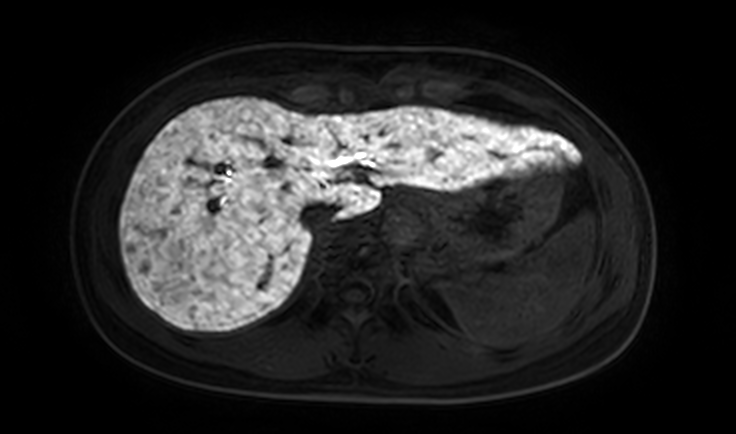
Liver MRI in the hepatobiliary phase after gadoxetic acid, axial image.
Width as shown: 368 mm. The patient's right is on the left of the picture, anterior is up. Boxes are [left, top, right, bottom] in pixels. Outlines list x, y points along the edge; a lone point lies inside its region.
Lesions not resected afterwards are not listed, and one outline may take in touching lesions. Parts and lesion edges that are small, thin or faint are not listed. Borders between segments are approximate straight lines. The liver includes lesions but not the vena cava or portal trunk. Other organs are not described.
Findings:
- Liver: outline 224,100 271,102 302,116 330,118 367,118 400,108 473,114 561,138 579,163 540,163 453,189 380,185 379,203 355,215 335,203 314,203 303,218 311,241 291,295 241,327 194,331 168,323 132,291 122,265 120,210 144,152 162,132 192,108
- Spleen: outline 578,218 591,218 595,241 591,267 577,299 541,331 517,343 482,343 474,339 440,295 440,286 464,274 513,278 536,261 556,232 565,230